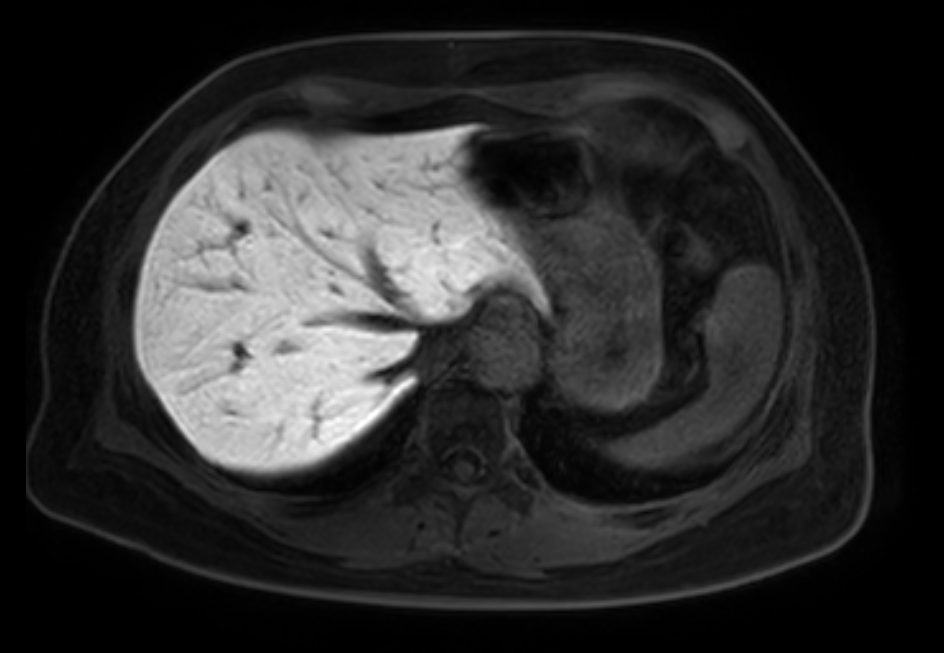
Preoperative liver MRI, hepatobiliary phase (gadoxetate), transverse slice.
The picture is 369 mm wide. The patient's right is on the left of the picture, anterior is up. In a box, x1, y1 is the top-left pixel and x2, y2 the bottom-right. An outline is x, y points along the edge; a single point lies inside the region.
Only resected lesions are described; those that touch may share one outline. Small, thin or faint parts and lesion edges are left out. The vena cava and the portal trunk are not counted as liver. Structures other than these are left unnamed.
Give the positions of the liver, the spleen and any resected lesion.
Liver: outline 465,125 481,129 461,141 461,174 540,280 548,316 526,295 485,283 471,290 467,307 456,315 368,314 379,328 412,334 413,343 372,377 391,395 347,441 312,460 266,469 226,464 203,453 147,379 135,343 144,261 174,197 216,154 255,133 286,131 330,141. The spleen lies at outline 757,266 778,275 784,298 783,342 759,401 720,437 689,455 663,464 612,462 606,450 610,442 643,434 674,418 679,410 694,407 706,394 713,344 707,336 711,311 734,270.
No lesion that was later resected is cut by this slice.